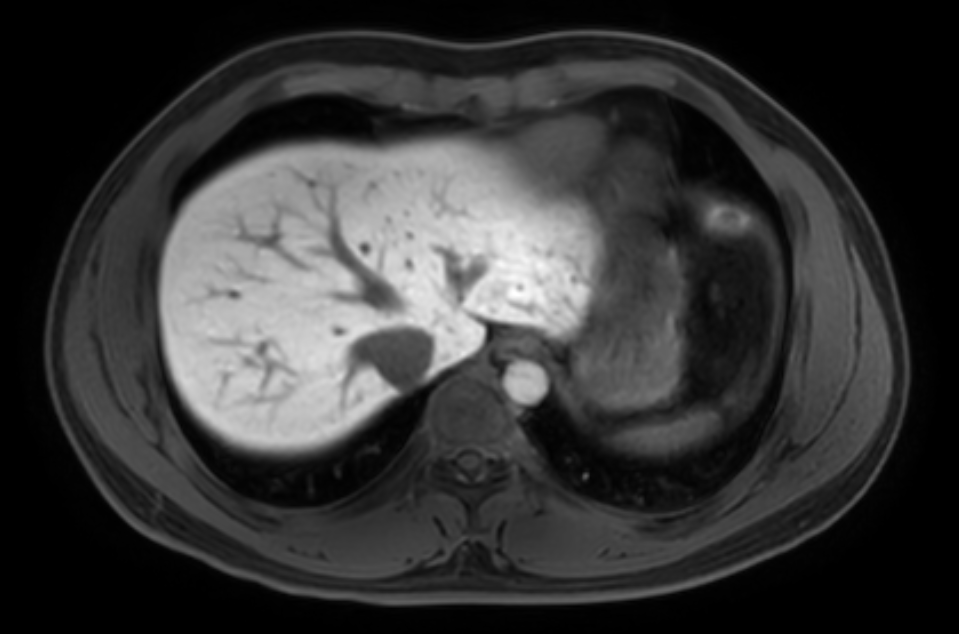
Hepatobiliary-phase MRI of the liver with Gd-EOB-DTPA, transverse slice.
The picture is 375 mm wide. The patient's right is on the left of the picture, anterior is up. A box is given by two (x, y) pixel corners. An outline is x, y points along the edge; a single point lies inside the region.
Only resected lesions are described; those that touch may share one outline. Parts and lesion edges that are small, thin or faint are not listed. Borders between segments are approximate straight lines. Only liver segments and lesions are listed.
Located structures:
- Couinaud segment I: (418, 308)-(483, 369)
- Couinaud segment II: outline (434, 141) (467, 143) (495, 152) (537, 196) (586, 212) (600, 239) (600, 254) (586, 309) (570, 332) (555, 337) (534, 325) (480, 321) (451, 307) (418, 321) (384, 150)
- Couinaud segment IV: outline (313, 143) (383, 150) (417, 323) (391, 305) (380, 286) (372, 284) (372, 289) (365, 284) (228, 174) (265, 152)
- Couinaud segment VII: (171, 358)-(392, 449)
- Couinaud segment VIII: outline (224, 173) (262, 198) (417, 325) (372, 332) (355, 344) (351, 357) (171, 364) (160, 311) (164, 251) (185, 205)
No lesion that was later resected is cut by this slice.